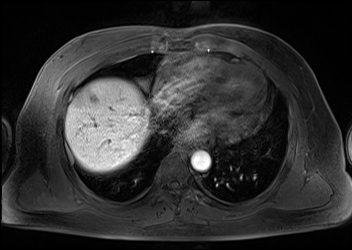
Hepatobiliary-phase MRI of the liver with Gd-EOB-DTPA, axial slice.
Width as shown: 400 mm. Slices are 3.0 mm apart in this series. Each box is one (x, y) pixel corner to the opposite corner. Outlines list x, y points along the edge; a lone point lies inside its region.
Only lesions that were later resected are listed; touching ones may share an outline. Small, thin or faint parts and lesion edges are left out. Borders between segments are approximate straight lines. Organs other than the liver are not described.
S4 lies at (119, 93). S7 lies at (102, 158). S8 lies at (92, 121). The focal liver lesion lies at (88, 92) to (98, 102), lying in S8, measuring 15 mm on this slice, darker than the surrounding parenchyma.